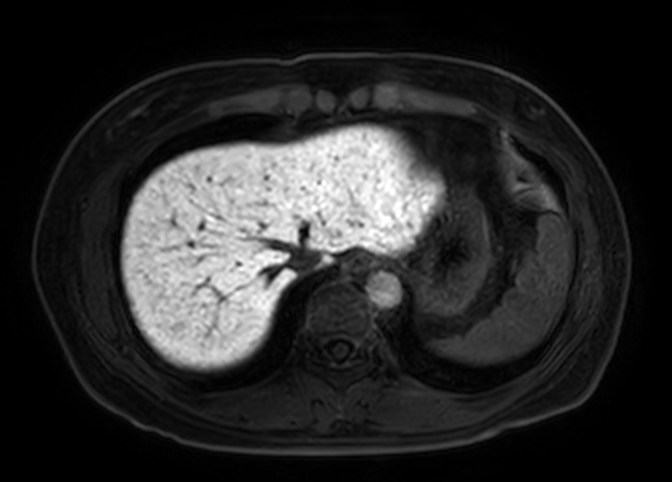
Gd-EOB-DTPA MRI, hepatobiliary phase, before liver resection, axial slice.
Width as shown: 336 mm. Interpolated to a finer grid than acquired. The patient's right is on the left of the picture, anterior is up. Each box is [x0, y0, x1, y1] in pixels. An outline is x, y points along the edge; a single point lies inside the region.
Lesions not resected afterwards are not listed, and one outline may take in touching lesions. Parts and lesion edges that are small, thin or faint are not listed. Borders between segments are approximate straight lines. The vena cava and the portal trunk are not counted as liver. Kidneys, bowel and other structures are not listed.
Findings:
- Liver: outline 354,126 399,132 441,178 443,201 415,243 389,257 352,245 332,251 331,265 314,269 330,252 312,247 305,227 297,243 272,241 285,261 267,273 293,275 259,343 219,367 166,357 142,329 124,281 122,244 136,194 160,168 198,150 289,146
- Spleen: outline 540,214 555,214 567,228 567,273 559,305 537,341 515,357 499,361 456,359 430,347 426,340 465,336 480,320 491,318 504,296 516,289 518,276 538,253
This slice passes through no resected lesion.